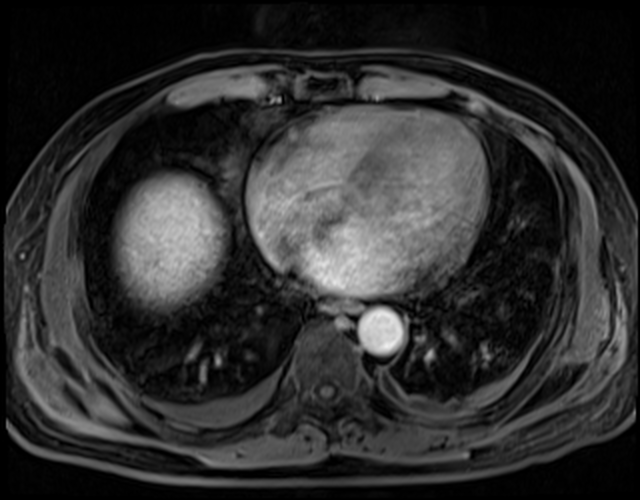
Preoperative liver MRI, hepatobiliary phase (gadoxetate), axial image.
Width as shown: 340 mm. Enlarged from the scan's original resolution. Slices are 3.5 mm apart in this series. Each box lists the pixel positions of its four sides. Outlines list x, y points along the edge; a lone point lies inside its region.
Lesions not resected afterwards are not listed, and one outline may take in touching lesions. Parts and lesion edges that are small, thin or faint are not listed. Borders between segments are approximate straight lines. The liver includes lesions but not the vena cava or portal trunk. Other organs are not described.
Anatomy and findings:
- Liver: outline (172, 178) (191, 182) (213, 208) (217, 247) (205, 275) (185, 293) (154, 297) (130, 279) (120, 255) (120, 232) (124, 216) (136, 196) (146, 186)
This slice passes through no resected lesion.